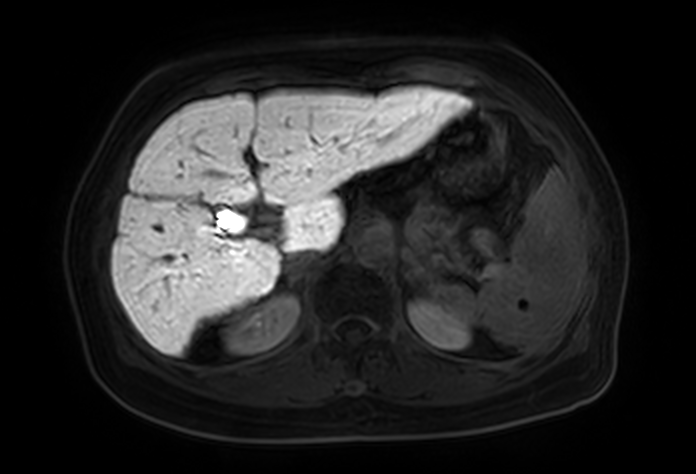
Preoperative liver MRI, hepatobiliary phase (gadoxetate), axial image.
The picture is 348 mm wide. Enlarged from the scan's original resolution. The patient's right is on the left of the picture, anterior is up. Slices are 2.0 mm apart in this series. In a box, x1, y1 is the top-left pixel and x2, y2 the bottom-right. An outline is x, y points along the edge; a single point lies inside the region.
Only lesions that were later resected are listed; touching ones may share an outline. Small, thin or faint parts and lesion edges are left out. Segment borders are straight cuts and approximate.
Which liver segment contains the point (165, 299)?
Segment VI.
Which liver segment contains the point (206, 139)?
Segment IV.
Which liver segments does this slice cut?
Segments I, III, IV, V and VI.
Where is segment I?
Outline 324,194 337,196 343,208 343,225 335,241 325,249 284,251 284,206.
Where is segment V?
Outline 148,138 213,202 197,203 211,214 211,225 224,238 236,242 263,240 277,252 277,259 112,261 112,242 120,235 120,206 130,193 132,166.
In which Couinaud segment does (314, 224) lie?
Segment I.